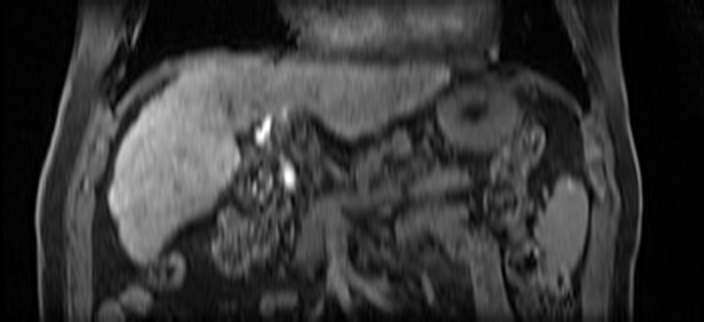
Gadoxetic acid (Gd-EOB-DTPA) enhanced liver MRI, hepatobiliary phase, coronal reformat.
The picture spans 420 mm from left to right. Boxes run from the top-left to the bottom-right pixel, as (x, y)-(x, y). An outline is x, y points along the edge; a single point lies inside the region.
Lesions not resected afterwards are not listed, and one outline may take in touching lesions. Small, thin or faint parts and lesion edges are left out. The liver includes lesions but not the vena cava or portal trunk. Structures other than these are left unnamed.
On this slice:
- Liver: outline (195, 55) (258, 55) (274, 65) (279, 60) (444, 65) (451, 79) (432, 95) (383, 115) (372, 130) (354, 135) (327, 130) (308, 110) (299, 110) (294, 120) (253, 120) (244, 130) (233, 130) (231, 139) (241, 159) (215, 204) (201, 215) (179, 220) (144, 265) (126, 250) (110, 204) (116, 152) (142, 106) (174, 86) (184, 74) (182, 66)
- Spleen: outline (561, 181) (574, 181) (583, 187) (585, 230) (575, 260) (568, 266) (553, 266) (538, 235) (538, 227) (546, 215) (552, 192)
No lesion that was later resected is cut by this slice.